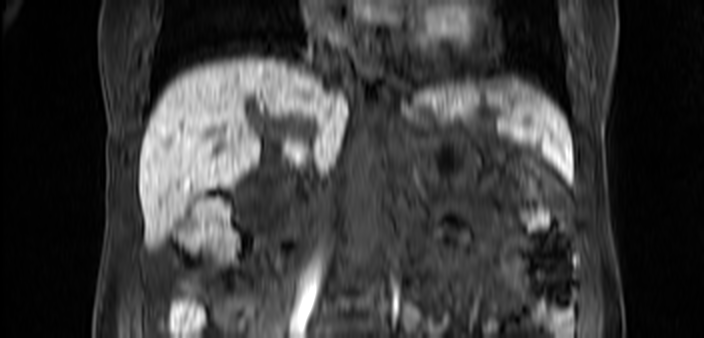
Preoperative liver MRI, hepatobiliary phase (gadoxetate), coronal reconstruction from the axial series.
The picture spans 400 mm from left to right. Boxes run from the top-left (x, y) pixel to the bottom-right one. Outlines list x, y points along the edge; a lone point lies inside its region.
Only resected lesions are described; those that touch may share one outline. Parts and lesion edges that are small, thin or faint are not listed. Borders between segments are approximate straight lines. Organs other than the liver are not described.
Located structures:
- Segment I: (296, 152) and (331, 114)
- Segment II: (508, 98)
- Segment III: (555, 138)
- Segment V: (179, 159)
- Segment VIII: (249, 88)
No lesion that was later resected is cut by this slice.